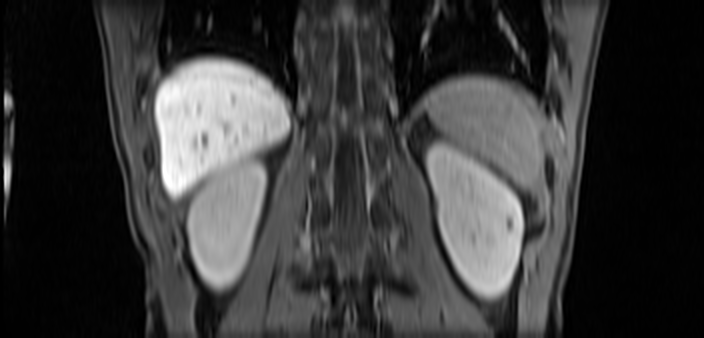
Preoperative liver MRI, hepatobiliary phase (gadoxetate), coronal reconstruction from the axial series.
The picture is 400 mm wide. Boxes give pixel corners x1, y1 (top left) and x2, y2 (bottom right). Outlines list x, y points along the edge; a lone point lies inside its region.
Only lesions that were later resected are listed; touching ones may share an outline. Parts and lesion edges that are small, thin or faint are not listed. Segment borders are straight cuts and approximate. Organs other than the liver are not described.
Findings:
- Segment 6: outline 155,116 288,116 289,130 278,142 270,142 258,152 247,152 245,157 237,157 234,163 225,163 222,168 213,168 177,200 174,194 168,194 164,180 160,178 162,154
- Segment 7: outline 201,58 226,58 229,63 242,63 245,69 252,69 255,74 268,79 283,96 285,115 156,115 156,96 162,80 174,74 181,63 198,63
No lesion that was later resected is cut by this slice.